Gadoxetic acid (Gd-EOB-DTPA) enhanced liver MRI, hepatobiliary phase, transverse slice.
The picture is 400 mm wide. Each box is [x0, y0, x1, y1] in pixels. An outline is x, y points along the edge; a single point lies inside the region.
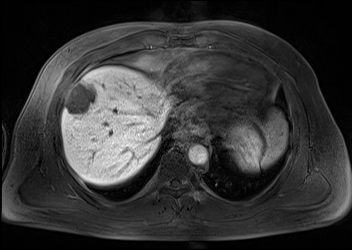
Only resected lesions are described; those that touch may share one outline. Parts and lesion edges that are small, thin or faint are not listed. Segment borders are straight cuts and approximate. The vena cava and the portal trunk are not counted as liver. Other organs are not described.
The liver lies at outline 104,67 121,67 151,79 165,91 171,101 171,105 162,128 157,134 160,137 160,142 148,160 127,177 112,182 95,182 82,177 68,161 66,156 67,154 63,148 62,133 60,129 62,111 67,93 75,83 88,72. The liver lesion occupies outline 87,83 92,84 96,91 95,101 83,114 67,113 65,110 66,95 74,85, lying in segment VIII, 44 mm across on this slice, hypointense relative to the liver.